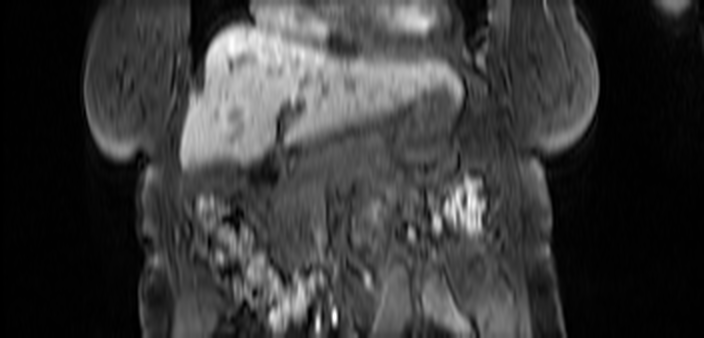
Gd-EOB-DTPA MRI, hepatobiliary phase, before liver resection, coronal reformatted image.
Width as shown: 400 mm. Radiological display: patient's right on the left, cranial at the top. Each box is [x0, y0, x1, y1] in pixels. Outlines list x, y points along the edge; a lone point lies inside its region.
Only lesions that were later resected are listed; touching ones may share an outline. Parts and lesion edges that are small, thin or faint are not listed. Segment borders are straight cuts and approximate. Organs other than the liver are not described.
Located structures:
- Segment 2: outline 326,53 348,53 351,58 440,58 457,75 463,93 459,104 452,89 429,89 426,94 415,94 408,105 306,105 324,83
- Segment 3: outline 306,106 387,106 387,109 363,110 360,115 345,115 343,120 331,120 328,126 319,126 316,131 305,131 296,142 287,142 288,128 293,121 298,120
- Segment 4: outline 244,32 272,32 321,48 325,77 316,94 289,99 281,107 268,152 213,157 207,163 206,149 220,148 240,130 254,75 266,61 259,47 244,40
- Segment 5: outline 189,116 238,116 239,130 220,147 207,147 204,163 183,168 178,143
- Segment 8: outline 231,26 240,26 243,40 259,48 265,59 263,67 255,70 253,88 241,114 187,116 192,91 197,91 199,100 204,93 206,54 214,38 221,32 228,32